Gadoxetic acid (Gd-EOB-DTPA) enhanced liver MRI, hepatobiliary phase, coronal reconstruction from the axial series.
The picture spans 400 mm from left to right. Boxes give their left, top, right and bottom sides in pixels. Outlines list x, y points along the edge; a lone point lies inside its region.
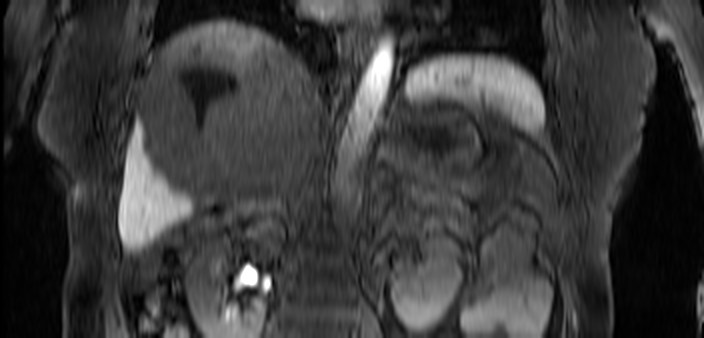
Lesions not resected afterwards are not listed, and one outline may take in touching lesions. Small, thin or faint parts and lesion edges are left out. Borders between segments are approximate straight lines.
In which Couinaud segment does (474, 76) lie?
S2.
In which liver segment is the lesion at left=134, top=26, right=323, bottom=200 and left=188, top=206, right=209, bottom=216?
S7 with extension into S6.
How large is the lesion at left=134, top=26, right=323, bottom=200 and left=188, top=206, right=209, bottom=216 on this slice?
About 110 mm (largest piece).
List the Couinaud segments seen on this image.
S2, S6 and S7.
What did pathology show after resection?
Hepatic hemangioma.